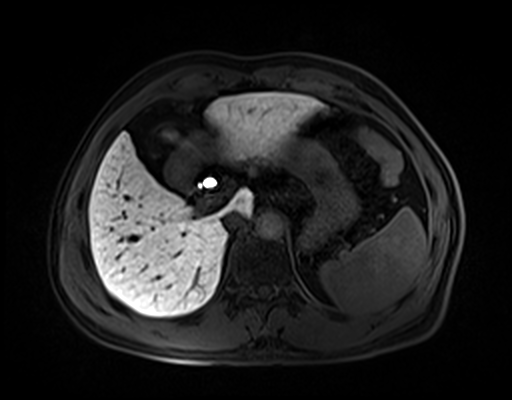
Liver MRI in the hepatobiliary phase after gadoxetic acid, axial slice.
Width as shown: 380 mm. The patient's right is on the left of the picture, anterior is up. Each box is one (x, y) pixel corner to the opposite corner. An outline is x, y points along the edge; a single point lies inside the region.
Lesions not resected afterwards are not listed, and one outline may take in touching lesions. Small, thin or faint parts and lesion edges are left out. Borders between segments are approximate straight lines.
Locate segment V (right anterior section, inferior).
Outline 122,132 129,136 135,155 145,171 164,190 183,200 191,212 192,220 219,214 219,223 202,225 177,235 111,229 92,231 90,196 94,182 106,152.
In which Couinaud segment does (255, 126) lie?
Segment III (left lateral section, inferior).
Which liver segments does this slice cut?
Segments I, III, V and VI.